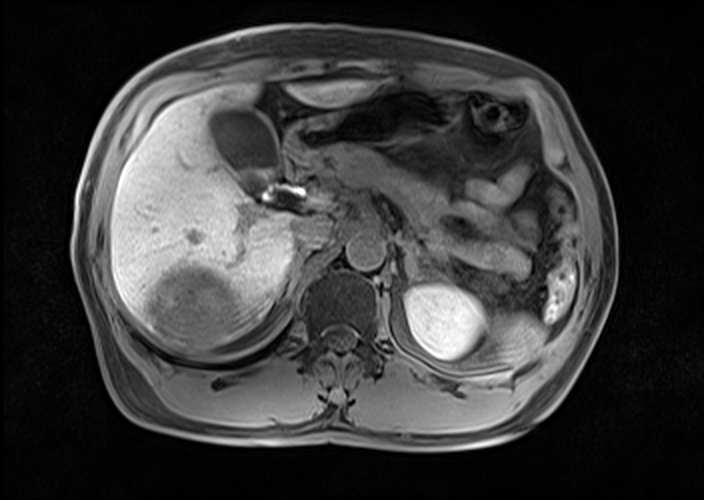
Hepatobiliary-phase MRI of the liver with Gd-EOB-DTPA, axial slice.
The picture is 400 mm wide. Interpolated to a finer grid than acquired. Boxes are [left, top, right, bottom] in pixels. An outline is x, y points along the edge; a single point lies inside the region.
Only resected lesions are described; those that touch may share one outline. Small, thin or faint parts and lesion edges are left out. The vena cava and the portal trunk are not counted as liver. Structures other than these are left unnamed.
{"liver": "[112, 84, 293, 349] and [286, 80, 379, 107]", "spleen": "[500, 320, 539, 361]", "right paraspinal musculature": "[168, 360, 331, 419]", "left paraspinal musculature": "[344, 366, 507, 427]", "liver lesion": "[142, 262, 243, 345]; longest diameter 59 mm here; darker than the surrounding parenchyma"}